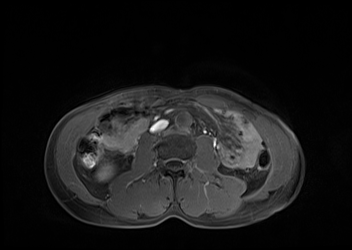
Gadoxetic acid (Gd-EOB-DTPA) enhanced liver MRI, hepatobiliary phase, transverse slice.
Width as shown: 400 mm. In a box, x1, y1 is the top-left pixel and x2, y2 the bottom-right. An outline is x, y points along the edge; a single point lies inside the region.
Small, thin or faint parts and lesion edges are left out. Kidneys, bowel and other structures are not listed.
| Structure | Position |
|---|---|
| right back muscle group (paraspinal) | x1=108 y1=180 x2=171 y2=218 |
| left back muscle group (paraspinal) | x1=179 y1=180 x2=240 y2=217 |